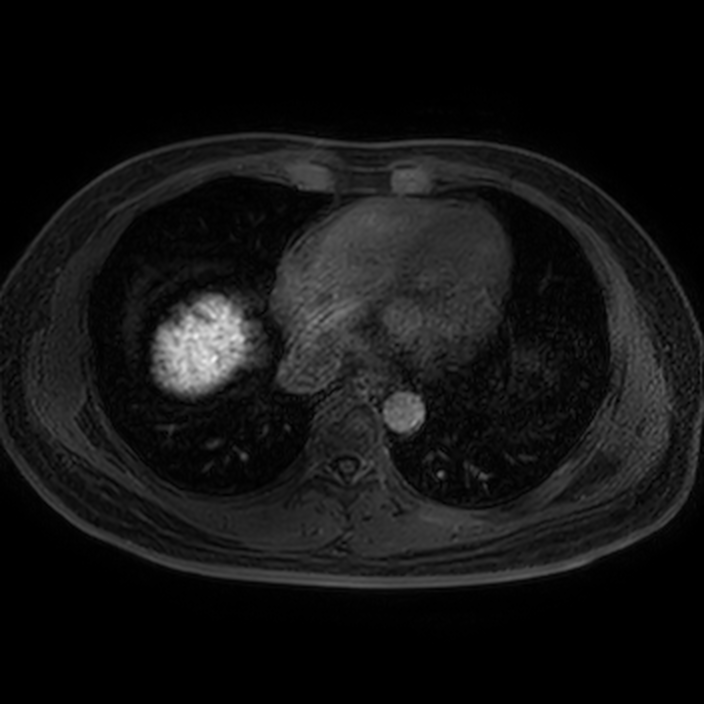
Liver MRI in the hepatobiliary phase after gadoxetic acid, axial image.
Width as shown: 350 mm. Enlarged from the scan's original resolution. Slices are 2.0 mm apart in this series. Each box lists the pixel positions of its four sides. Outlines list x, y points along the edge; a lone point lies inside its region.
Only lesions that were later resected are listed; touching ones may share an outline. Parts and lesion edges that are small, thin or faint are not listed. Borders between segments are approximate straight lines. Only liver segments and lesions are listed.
On this slice:
- Segment 4: (219, 321)
- Segment 8: (186, 363)
No resected lesion lies on this slice.